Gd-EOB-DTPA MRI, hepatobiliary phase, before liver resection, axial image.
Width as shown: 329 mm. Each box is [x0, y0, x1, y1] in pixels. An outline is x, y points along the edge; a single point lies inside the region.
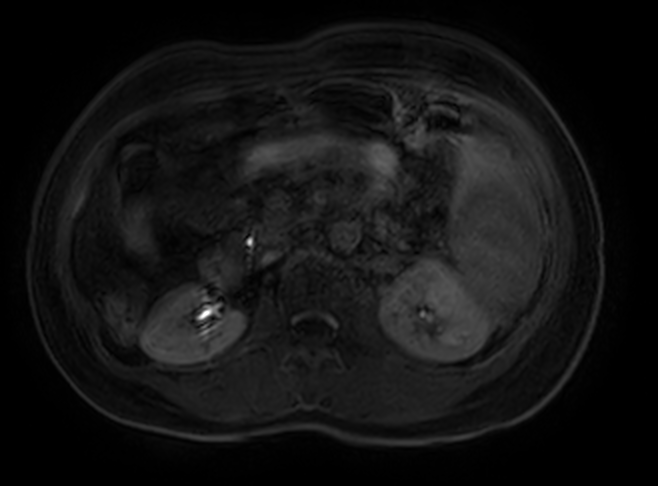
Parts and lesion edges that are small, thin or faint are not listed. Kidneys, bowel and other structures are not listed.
The spleen is seen at [452, 148, 539, 307].